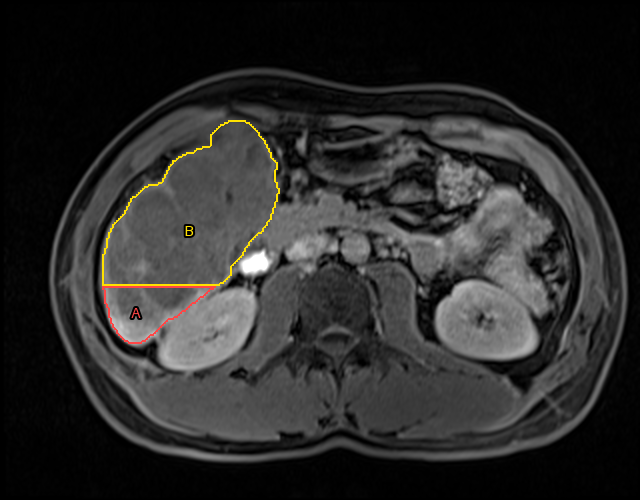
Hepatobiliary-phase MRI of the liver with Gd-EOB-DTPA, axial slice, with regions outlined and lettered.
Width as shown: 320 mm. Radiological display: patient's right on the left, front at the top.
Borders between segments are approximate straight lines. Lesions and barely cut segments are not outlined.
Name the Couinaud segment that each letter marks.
A: segment VI
B: segment V